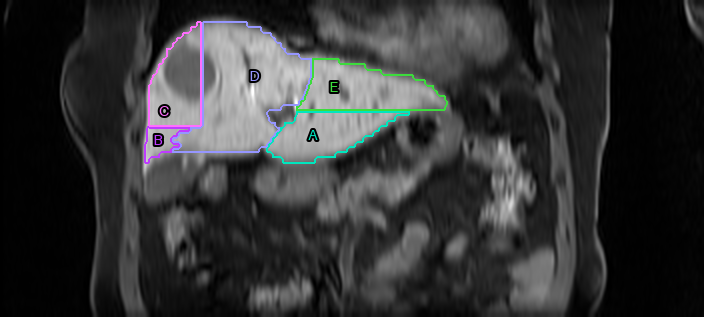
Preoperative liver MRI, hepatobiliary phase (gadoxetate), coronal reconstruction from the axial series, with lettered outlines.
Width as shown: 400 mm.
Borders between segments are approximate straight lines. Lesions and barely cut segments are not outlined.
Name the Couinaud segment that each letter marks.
A: S3
B: S5
C: S8
D: S4
E: S2